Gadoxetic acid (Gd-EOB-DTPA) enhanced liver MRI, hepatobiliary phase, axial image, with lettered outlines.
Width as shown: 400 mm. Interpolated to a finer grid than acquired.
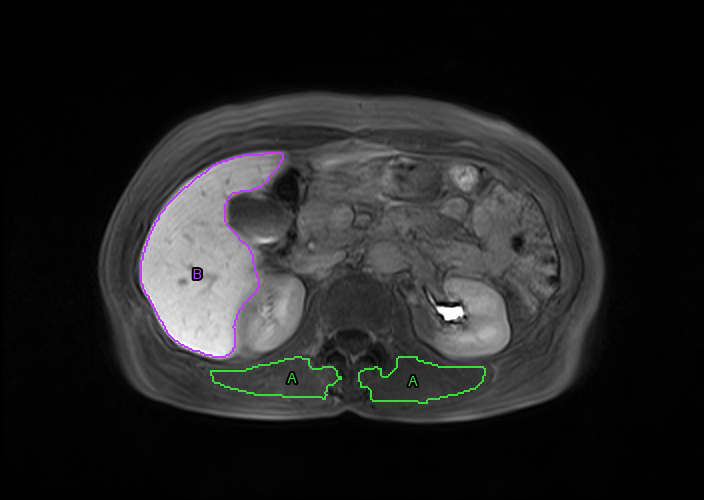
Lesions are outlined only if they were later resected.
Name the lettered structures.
A: paraspinal muscle group (erector spinae)
B: liver